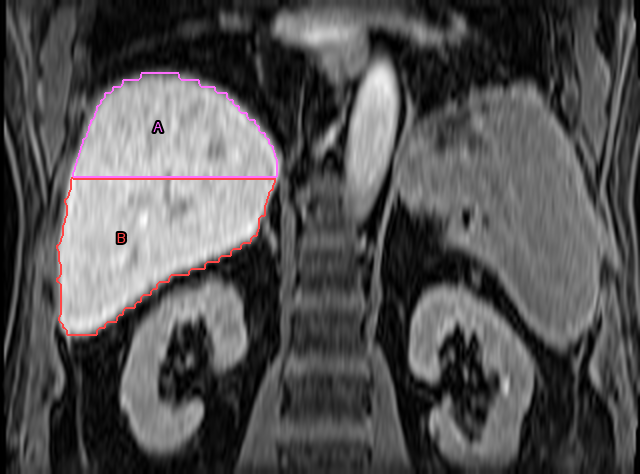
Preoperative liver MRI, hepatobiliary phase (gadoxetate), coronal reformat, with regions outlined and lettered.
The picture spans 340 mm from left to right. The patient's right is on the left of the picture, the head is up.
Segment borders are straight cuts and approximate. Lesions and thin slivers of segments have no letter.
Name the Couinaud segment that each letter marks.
A: segment 7
B: segment 6